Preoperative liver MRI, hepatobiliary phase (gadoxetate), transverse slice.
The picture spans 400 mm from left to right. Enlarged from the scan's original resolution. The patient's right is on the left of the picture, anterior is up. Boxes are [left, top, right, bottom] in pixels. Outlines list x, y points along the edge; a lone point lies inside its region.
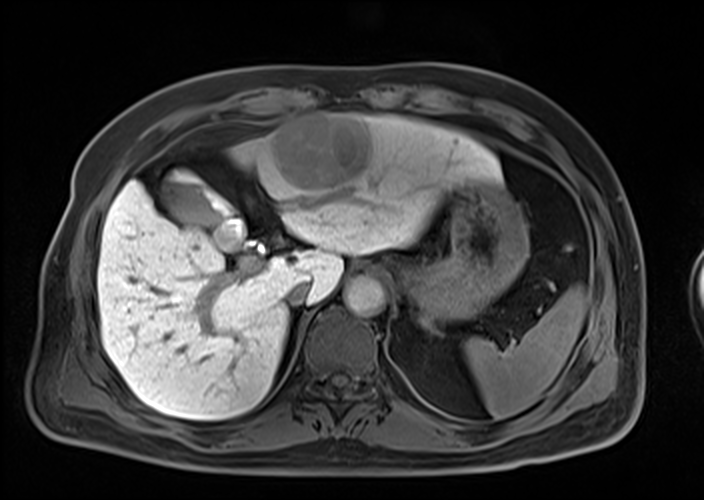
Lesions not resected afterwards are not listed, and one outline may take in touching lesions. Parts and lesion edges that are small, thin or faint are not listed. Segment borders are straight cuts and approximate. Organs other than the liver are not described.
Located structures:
- Segment 1: outline 316,248 337,254 343,260 343,271 327,297 319,303 306,305 310,282 302,281 286,295 268,262 278,254
- Segment 3: [258, 112, 501, 257]
- Segment 4: [232, 140, 257, 169]
- Segment 5: outline 130,180 139,182 153,209 162,218 182,230 201,234 221,254 225,260 223,275 228,282 257,274 269,264 271,273 287,296 283,307 98,319 102,234 118,192
- Segment 6: [98, 308, 289, 419]
- Focal liver lesion: [270, 112, 367, 189]; located in segment 3; measuring 56 mm on this slice; hypointense relative to the liver